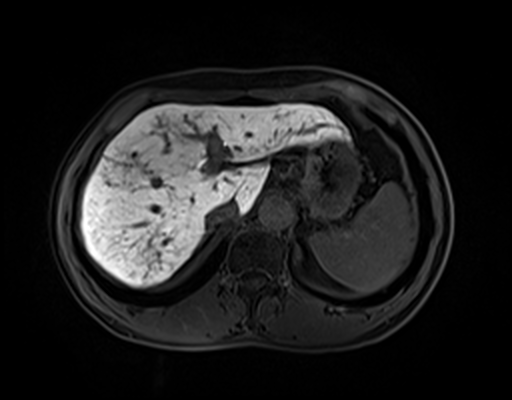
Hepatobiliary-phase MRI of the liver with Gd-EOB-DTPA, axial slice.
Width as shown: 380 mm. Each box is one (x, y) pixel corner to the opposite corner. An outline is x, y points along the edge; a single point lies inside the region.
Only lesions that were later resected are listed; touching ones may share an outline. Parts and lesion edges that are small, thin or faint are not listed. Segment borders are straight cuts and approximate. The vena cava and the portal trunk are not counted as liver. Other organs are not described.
Findings:
- Liver: outline 164,104 309,104 331,112 349,128 353,141 322,137 253,161 236,161 215,127 204,133 204,176 263,164 263,185 245,213 235,199 212,207 197,245 169,277 132,285 90,255 82,233 84,192 108,144 138,114
- Spleen: outline 388,184 397,186 407,200 411,234 407,255 397,271 379,287 358,289 346,285 332,277 318,263 310,247 310,238 318,232 343,234 353,230 354,222 362,208 371,204 380,190
This slice passes through no resected lesion.